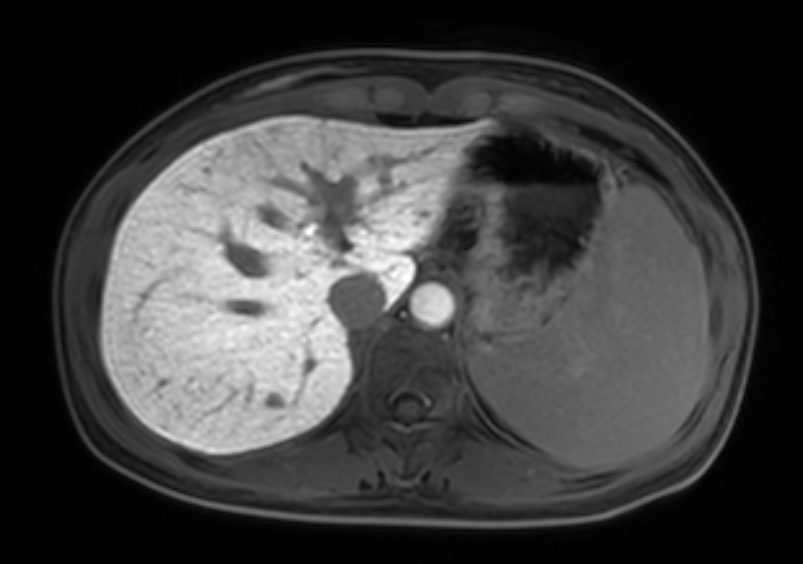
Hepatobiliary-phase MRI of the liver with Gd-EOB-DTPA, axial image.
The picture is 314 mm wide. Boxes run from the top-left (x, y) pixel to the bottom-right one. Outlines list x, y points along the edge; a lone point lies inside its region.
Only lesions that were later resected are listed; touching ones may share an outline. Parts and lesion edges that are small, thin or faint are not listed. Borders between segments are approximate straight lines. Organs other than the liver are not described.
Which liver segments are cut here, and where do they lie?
Couinaud segment I lies at (336, 244) to (415, 301). Couinaud segment III occupies (314, 117) to (479, 251). Couinaud segment IV lies at outline 294,115 313,117 327,180 320,180 313,192 315,233 334,257 190,151 222,133. Couinaud segment VII lies at (101, 306) to (351, 453). Couinaud segment VIII: outline 188,152 336,260 339,278 331,287 328,305 103,312 110,257 122,221 144,190.
No resected lesion lies on this slice.